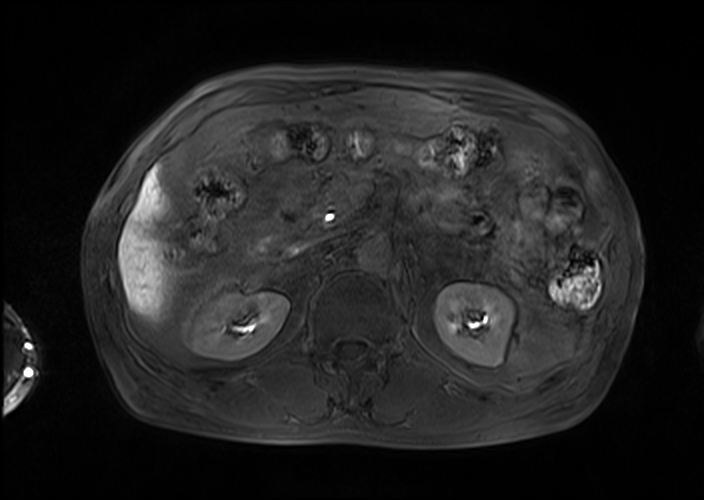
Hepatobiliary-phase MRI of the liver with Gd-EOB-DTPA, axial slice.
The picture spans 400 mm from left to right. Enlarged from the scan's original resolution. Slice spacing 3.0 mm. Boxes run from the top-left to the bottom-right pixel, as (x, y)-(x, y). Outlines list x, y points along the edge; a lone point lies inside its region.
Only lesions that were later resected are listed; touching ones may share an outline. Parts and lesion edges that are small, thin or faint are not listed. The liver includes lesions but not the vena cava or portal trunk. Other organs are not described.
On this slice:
- Liver: outline (150, 172) (155, 172) (155, 179) (167, 200) (167, 207) (152, 213) (143, 228) (161, 252) (163, 301) (157, 315) (142, 313) (130, 303) (120, 259) (122, 234) (140, 201)
- Right paraspinal muscle group (erector spinae): (290, 392)
- Left paraspinal muscle group (erector spinae): (414, 397)
This slice passes through no resected lesion.